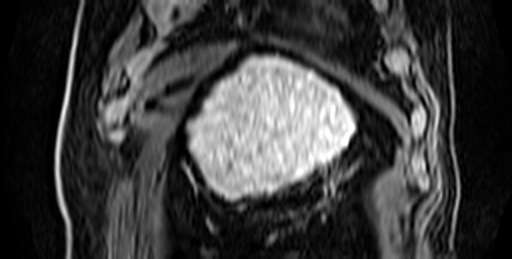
Hepatobiliary-phase MRI of the liver with Gd-EOB-DTPA, coronal reconstruction from the axial series.
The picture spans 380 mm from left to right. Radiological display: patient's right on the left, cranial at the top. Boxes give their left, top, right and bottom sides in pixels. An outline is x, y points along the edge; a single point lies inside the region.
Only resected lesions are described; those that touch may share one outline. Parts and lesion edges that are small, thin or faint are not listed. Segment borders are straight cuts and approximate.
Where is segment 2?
Outline (250, 57) (279, 57) (281, 61) (291, 61) (293, 65) (299, 65) (301, 69) (314, 73) (335, 92) (214, 92) (221, 81) (232, 77).
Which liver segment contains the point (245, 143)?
Segment 3.
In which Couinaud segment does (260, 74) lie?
Segment 2.
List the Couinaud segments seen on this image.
Segments 2 and 3.